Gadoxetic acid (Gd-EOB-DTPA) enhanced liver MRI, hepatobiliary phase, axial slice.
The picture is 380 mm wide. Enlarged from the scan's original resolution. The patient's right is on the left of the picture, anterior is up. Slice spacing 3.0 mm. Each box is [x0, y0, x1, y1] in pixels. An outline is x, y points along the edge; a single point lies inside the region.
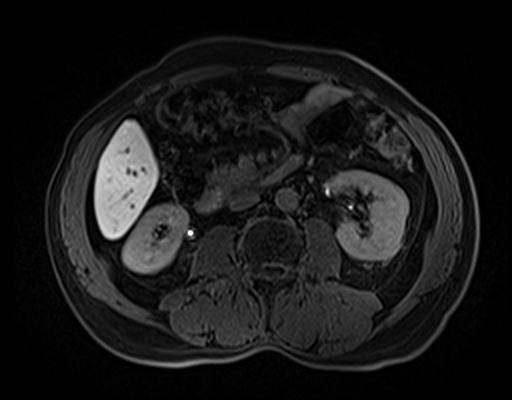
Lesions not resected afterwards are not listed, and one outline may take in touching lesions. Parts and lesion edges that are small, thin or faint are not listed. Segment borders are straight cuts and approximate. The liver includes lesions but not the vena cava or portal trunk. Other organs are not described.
{"liver": "[94, 122, 157, 237]", "right paraspinal musculature": "[170, 286, 259, 345]", "left paraspinal musculature": "[268, 284, 373, 355]"}
This slice passes through no resected lesion.